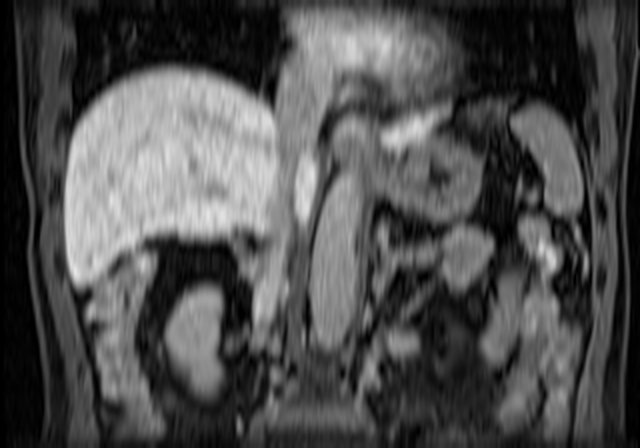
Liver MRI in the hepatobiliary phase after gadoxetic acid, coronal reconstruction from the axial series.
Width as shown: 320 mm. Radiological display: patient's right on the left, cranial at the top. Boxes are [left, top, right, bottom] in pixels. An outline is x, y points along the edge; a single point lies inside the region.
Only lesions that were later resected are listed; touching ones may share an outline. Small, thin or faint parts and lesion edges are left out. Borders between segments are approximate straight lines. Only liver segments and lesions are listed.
Segment I is seen at outline 303,147 313,148 321,169 319,194 311,222 297,223 290,204 285,202 280,216 273,211 271,236 259,237 254,229 254,189 258,187 258,176 268,175 279,161 281,173 292,175. Segment II lies at outline 397,119 442,119 443,124 435,127 430,139 419,139 416,146 383,146 380,134 387,126 394,126. Segment V is seen at outline 66,189 207,189 209,196 226,196 228,189 253,189 255,215 236,230 225,230 222,237 145,237 142,244 119,251 94,286 75,286 64,264. Segment VIII is seen at outline 145,63 200,63 203,70 222,70 225,77 236,77 239,84 256,91 269,106 279,134 277,166 257,176 256,188 65,188 70,141 80,113 105,84 126,77 129,70 142,70.